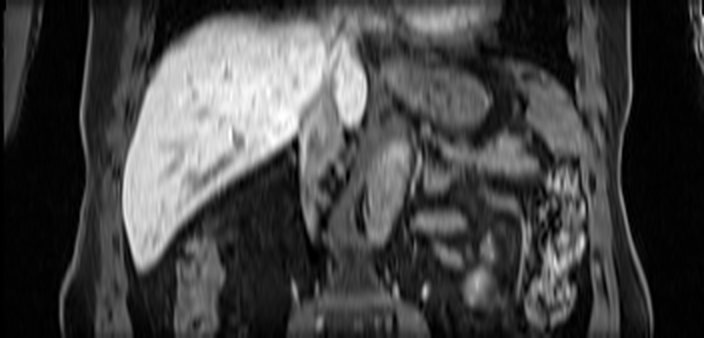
Preoperative liver MRI, hepatobiliary phase (gadoxetate), coronal reformat.
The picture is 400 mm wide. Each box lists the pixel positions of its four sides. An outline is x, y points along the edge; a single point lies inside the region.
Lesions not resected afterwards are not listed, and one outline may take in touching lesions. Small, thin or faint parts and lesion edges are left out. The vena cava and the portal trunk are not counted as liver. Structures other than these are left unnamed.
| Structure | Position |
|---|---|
| liver | outline (222, 11) (261, 21) (296, 21) (318, 32) (325, 72) (317, 80) (317, 98) (299, 117) (288, 142) (224, 179) (208, 200) (199, 200) (151, 267) (137, 274) (122, 191) (146, 91) (166, 48) (201, 16) and outline (341, 58) (350, 58) (353, 63) (360, 63) (367, 80) (361, 125) (355, 126) (352, 131) (344, 130) (334, 104) (334, 70) |
| spleen | outline (534, 85) (557, 85) (565, 96) (567, 109) (573, 112) (575, 122) (572, 147) (549, 147) (544, 133) (530, 120) (530, 91) |
This slice passes through no resected lesion.